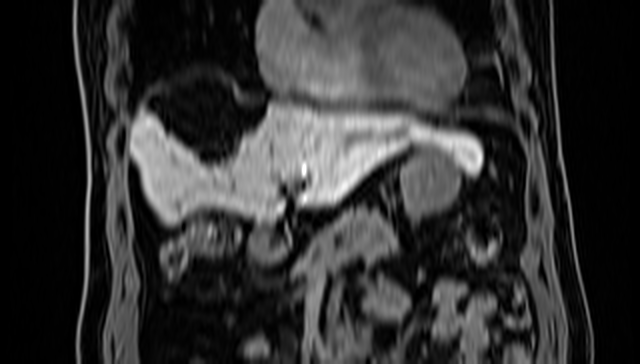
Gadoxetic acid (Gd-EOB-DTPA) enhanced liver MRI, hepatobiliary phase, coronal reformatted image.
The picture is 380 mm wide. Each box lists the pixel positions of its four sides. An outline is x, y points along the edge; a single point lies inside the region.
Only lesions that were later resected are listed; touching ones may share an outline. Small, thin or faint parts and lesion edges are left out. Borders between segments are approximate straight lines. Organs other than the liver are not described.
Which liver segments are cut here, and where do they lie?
S2 lies at outline (311, 111) (402, 111) (405, 116) (416, 116) (424, 126) (434, 126) (436, 131) (458, 131) (461, 137) (473, 137) (481, 153) (481, 165) (476, 176) (469, 176) (468, 168) (445, 146) (408, 141) (364, 176) (312, 176) (316, 132). S3 is seen at outline (312, 177) (357, 177) (357, 180) (350, 191) (328, 206) (299, 206) (298, 193) (304, 190). S4 is seen at outline (273, 101) (292, 101) (295, 106) (307, 107) (315, 132) (311, 171) (279, 183) (283, 203) (281, 216) (244, 216) (242, 211) (215, 206) (212, 201) (212, 167) (224, 167) (238, 155) (242, 142) (254, 137) (264, 125). S5 occupies outline (142, 172) (211, 172) (211, 201) (206, 206) (187, 211) (179, 221) (162, 221) (148, 200) (142, 185). S8 lies at outline (141, 111) (146, 111) (158, 121) (169, 137) (175, 137) (181, 147) (185, 147) (203, 167) (211, 167) (211, 171) (141, 171) (130, 145) (132, 127).
This slice passes through no resected lesion.